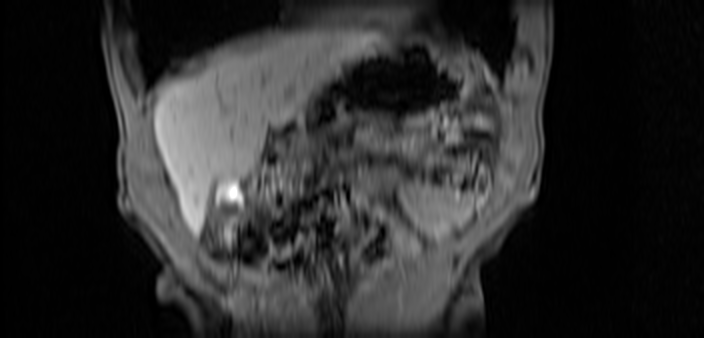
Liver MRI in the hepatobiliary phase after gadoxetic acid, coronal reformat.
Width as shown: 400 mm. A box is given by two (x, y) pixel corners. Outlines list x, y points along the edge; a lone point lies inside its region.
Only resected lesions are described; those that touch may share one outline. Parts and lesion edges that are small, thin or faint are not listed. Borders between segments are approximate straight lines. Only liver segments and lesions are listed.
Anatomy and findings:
- Segment 2: (319, 54)
- Segment 3: (288, 105)
- Segment 4: (224, 112)
- Segment 5: (172, 141)
- Segment 8: (168, 109)
This slice passes through no resected lesion.